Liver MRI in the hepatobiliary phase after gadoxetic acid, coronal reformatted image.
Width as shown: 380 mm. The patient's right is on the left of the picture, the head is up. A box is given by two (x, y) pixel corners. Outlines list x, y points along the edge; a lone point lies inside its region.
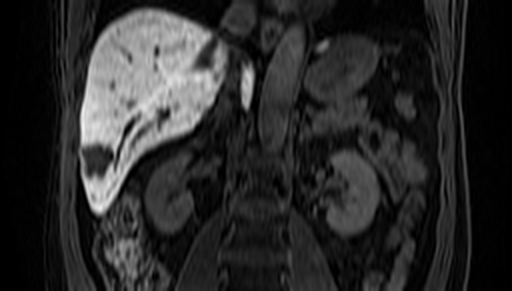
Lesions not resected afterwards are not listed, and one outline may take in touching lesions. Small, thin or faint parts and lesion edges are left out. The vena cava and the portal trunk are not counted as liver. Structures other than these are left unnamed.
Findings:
- Liver: (78, 8)-(223, 213) and (240, 65)-(253, 104)
- Hepatic lesion: (80, 141)-(115, 181); measuring 36 mm on this slice; darker than the surrounding parenchyma